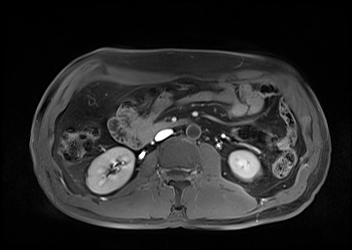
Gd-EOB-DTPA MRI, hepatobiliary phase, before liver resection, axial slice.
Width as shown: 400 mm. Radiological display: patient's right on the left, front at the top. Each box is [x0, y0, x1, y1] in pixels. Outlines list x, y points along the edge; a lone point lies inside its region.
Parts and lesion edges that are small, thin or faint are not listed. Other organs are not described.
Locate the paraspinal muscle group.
The right paraspinal muscle group occupies outline 149,186 156,189 159,187 171,188 173,200 169,211 165,216 131,217 107,213 102,211 99,207 102,203 112,202 128,197 138,190. The left paraspinal muscle group occupies outline 204,183 225,191 250,197 254,200 255,203 252,207 230,216 188,217 186,214 186,208 182,201 183,192 187,188 197,187.